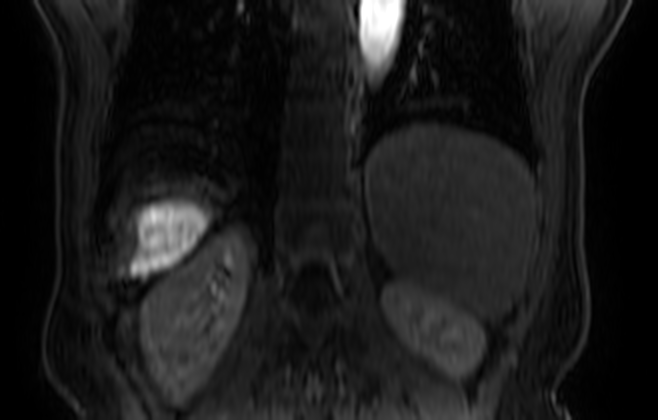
Preoperative liver MRI, hepatobiliary phase (gadoxetate), coronal reconstruction from the axial series.
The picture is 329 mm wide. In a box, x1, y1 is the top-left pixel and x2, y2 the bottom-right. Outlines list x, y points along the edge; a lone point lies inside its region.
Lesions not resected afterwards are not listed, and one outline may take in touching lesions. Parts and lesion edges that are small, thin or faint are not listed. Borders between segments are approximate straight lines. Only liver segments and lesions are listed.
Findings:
- Segment 6: x1=124 y1=204 x2=215 y2=279
This slice passes through no resected lesion.